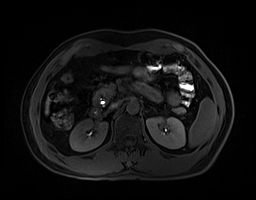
Gd-EOB-DTPA MRI, hepatobiliary phase, before liver resection, axial slice.
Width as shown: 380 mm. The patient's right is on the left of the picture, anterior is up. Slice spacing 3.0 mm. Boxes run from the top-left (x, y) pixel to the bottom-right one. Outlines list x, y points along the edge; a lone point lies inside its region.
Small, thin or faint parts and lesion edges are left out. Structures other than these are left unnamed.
Findings:
- Spleen: outline 206,98 208,98 211,101 212,105 214,107 214,118 205,138 194,146 190,143 190,132 193,124 199,115 200,106
- Right back muscle group (paraspinal): outline 111,150 114,153 115,157 118,156 121,152 128,155 128,160 123,162 123,167 117,171 106,173 86,171 69,164 66,160 69,157 75,157 79,160 86,158 92,159 101,153
- Left back muscle group (paraspinal): outline 148,151 160,153 168,158 187,158 191,156 191,158 185,166 178,170 159,173 142,169 138,167 139,164 137,162 135,163 134,161 132,161 134,152 138,152 139,155 145,155